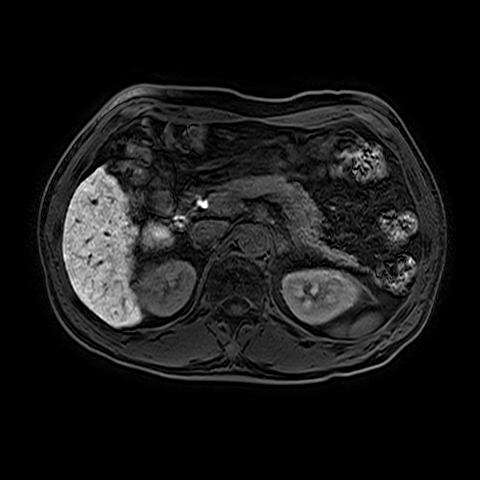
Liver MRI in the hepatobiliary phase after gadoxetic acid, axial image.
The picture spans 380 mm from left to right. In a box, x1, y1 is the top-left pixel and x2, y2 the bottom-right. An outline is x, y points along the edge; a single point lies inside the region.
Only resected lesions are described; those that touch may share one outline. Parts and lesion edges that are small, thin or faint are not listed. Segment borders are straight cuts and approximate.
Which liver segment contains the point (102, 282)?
Segment VI (right posterior section, inferior).
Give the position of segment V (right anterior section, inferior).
Outline 100,167 115,181 125,199 127,226 131,229 128,251 64,259 63,234 70,202 79,185.
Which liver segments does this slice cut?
Segments V and VI.
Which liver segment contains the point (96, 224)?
Segment V (right anterior section, inferior).
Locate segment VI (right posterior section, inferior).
Outline 124,252 128,252 130,259 128,286 134,296 140,318 132,324 114,326 81,300 71,283 64,260.